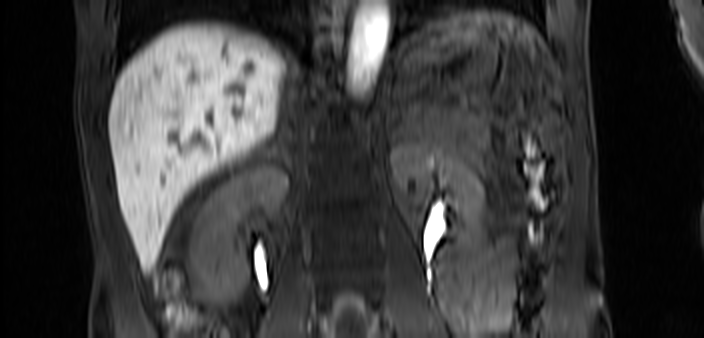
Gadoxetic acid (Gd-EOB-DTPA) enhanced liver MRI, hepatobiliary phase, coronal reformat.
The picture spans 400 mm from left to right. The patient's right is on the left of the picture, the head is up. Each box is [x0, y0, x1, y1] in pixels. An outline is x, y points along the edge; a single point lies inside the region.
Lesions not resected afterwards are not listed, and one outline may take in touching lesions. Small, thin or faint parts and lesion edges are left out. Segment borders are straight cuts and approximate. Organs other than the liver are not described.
Segment VI occupies outline 110,111 275,111 271,130 260,142 241,152 239,157 231,157 228,163 221,163 210,173 203,173 181,196 173,207 148,274 144,273 118,199 108,130. Segment VII is seen at [110, 21, 279, 110].
No resected lesion lies on this slice.